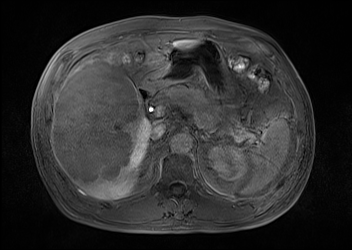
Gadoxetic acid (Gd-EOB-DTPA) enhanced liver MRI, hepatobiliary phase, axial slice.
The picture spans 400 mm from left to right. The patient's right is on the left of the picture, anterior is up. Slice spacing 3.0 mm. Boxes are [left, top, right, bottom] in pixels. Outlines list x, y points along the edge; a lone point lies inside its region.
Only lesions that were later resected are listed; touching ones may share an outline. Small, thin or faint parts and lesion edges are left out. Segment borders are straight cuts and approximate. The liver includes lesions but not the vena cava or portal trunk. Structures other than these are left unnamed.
Liver: outline 91,61 102,61 113,64 128,76 140,98 144,116 147,119 150,127 147,146 137,166 137,173 132,186 124,196 116,199 101,198 87,193 67,175 57,161 52,149 51,125 53,119 53,107 58,92 65,79 72,72 81,65 and outline 177,40 197,40 200,42 200,44 188,50 180,50 173,46 174,42. The spleen occupies outline 279,120 284,121 288,133 287,149 282,164 276,170 270,181 265,183 259,190 244,194 242,193 243,187 250,181 253,173 253,155 258,153 260,147 264,144 269,126. The liver lesion lies at outline 96,61 113,64 128,76 138,94 141,112 136,123 135,148 126,166 112,179 84,182 75,178 56,155 54,146 56,104 66,81 87,64, in Couinaud segment V, longest diameter 140 mm here, hypointense to the surrounding liver.